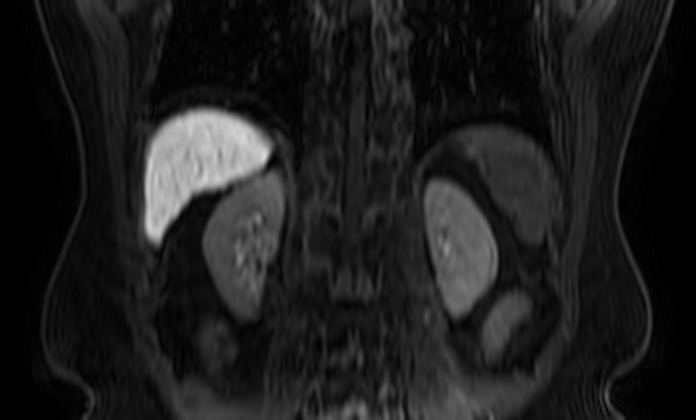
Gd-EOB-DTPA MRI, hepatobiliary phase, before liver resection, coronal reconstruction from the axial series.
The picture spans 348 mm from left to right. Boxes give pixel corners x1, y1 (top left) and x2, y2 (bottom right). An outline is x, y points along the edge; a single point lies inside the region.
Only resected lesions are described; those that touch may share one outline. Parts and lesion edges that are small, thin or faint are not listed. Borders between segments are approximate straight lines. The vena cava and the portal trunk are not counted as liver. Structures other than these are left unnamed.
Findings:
- Liver: outline 195,108 214,108 238,116 259,133 267,145 267,154 258,171 231,179 210,191 195,191 165,225 159,238 153,239 146,230 144,190 150,145 169,120
- Spleen: outline 481,144 524,144 519,150 539,161 527,165 535,177 541,213 539,234 534,239 518,234 516,221 494,198 482,170 486,153 478,150